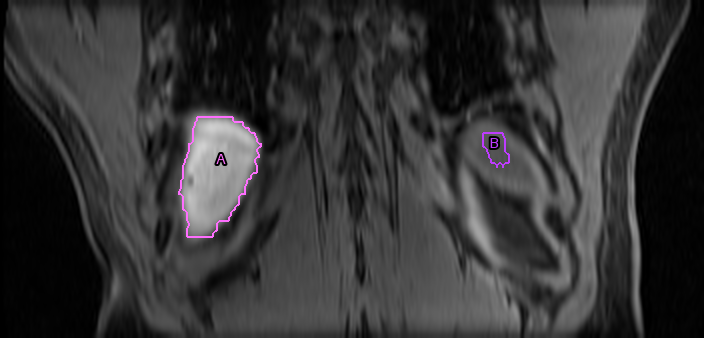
Preoperative liver MRI, hepatobiliary phase (gadoxetate), coronal reconstruction from the axial series, with lettered outlines.
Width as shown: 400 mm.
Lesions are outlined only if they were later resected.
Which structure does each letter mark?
A: liver
B: spleen